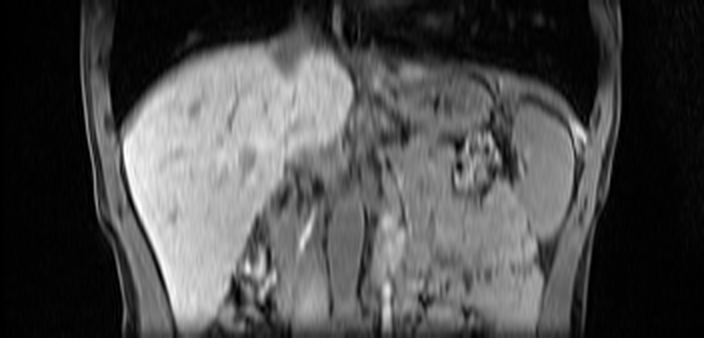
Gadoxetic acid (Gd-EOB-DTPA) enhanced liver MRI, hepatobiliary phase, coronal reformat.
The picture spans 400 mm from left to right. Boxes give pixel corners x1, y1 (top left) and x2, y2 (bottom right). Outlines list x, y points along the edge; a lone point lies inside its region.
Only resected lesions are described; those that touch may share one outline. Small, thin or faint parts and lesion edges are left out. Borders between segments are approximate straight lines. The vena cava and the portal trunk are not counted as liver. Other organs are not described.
The liver lies at x1=124 y1=48 x2=355 y2=332. Spleen: x1=514 y1=106 x2=573 y2=242.
No resected lesion lies on this slice.